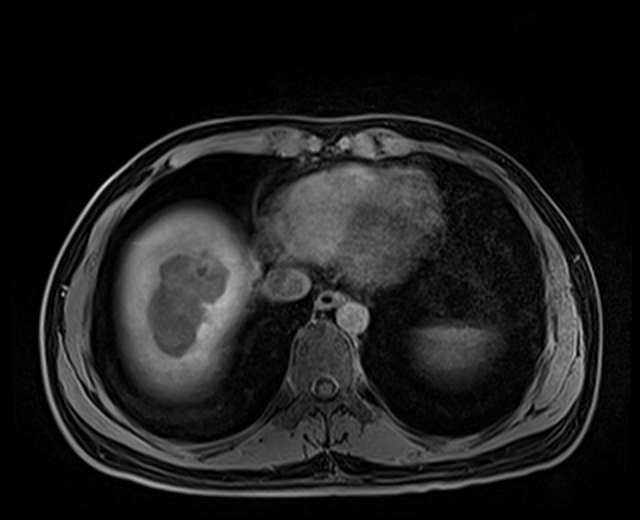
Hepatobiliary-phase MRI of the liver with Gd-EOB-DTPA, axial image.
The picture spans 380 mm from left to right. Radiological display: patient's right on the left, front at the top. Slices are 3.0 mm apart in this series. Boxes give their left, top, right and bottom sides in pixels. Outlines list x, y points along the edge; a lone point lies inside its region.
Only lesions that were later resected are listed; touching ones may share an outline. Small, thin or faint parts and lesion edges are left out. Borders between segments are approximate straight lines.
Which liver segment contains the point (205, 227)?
Segment 4.
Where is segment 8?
Outline (160, 220) (247, 270) (249, 289) (239, 305) (131, 329) (126, 327) (122, 315) (122, 272) (126, 256) (132, 244).
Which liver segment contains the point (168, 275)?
Segment 8.
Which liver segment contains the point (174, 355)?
Segment 7.
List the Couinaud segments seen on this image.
Segments 4, 7 and 8.
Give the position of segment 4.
Outline (188, 208) (211, 212) (227, 226) (241, 250) (243, 265) (216, 253) (164, 219) (172, 212).
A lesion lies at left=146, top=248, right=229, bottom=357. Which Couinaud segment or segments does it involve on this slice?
Segment 8 with extension into segment 7.
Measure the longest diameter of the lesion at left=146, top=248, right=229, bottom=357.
About 68 mm.
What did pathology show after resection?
Hepatocellular carcinoma.